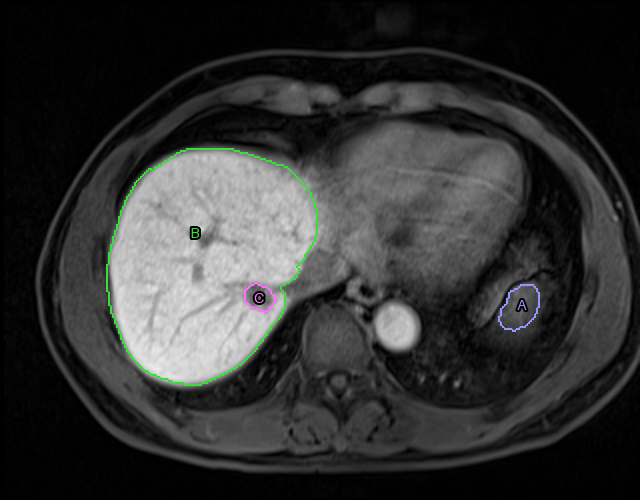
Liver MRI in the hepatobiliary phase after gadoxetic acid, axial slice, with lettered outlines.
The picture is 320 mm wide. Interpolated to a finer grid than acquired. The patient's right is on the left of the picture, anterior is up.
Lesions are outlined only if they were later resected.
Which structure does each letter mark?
A: spleen
B: liver
C: liver lesion (later resected)